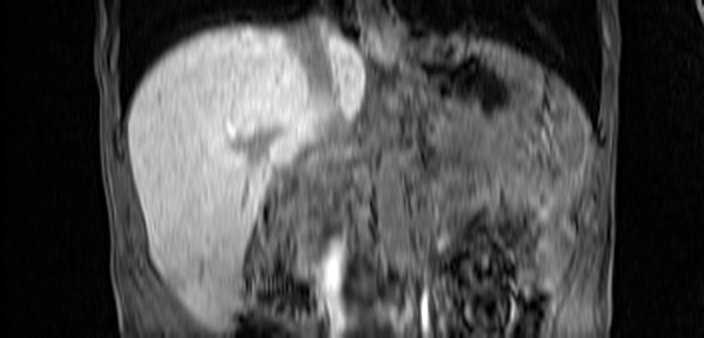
Gadoxetic acid (Gd-EOB-DTPA) enhanced liver MRI, hepatobiliary phase, coronal reformatted image.
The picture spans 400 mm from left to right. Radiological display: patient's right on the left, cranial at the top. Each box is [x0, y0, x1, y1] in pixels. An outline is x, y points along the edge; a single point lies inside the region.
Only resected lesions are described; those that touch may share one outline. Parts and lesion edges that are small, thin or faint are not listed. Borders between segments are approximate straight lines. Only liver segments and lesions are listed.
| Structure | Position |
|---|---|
| segment I (caudate lobe) | outline 329,32 352,37 351,46 363,54 365,98 352,126 339,120 326,131 298,131 306,125 312,90 318,90 328,77 |
| segment IV (left medial section) | outline 309,95 309,104 305,107 305,125 304,126 299,126 297,128 297,131 292,131 292,122 290,120 290,117 294,116 296,114 300,104 300,101 301,100 306,100 |
| segment V (right anterior section, inferior) | outline 128,132 305,132 301,151 293,152 288,163 273,165 243,254 243,304 227,318 224,332 202,326 202,318 172,294 150,257 |
| segment VIII (right anterior section, superior) | outline 223,21 280,26 287,46 299,54 311,93 299,101 295,114 289,117 291,131 127,131 126,112 132,96 158,54 173,42 200,32 203,26 221,26 |
This slice passes through no resected lesion.